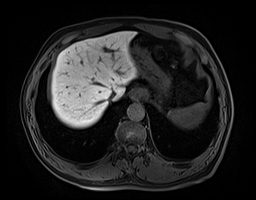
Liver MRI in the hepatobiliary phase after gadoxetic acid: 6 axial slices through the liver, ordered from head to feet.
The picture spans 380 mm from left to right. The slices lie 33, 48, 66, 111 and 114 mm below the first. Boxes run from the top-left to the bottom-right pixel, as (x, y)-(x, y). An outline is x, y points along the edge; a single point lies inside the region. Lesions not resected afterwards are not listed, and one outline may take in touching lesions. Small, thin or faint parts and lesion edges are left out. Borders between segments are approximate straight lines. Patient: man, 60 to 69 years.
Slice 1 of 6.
Cuts S1, S2, S4, S7 and S8.
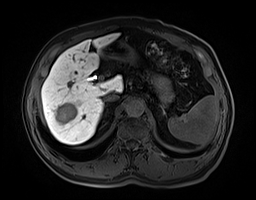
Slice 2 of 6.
Cuts S1, S3, S4, S7 and S8. Liver lesion at (56, 103)-(77, 124), in S7, measuring 37 mm on this slice, darker than the surrounding parenchyma.
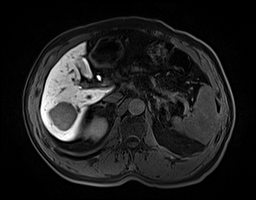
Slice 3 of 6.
Cuts S4, S5 and S6. Liver lesion at (49, 102)-(76, 131), located in S6, measuring 46 mm on this slice, hypointense relative to the liver.
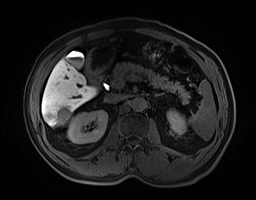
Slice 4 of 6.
Cuts S5 and S6. Liver lesion at (57, 107)-(70, 123), located in S6, longest diameter 27 mm here, hypointense to the surrounding liver.
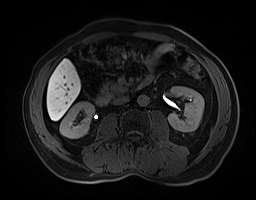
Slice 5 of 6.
Cuts S5 and S6.
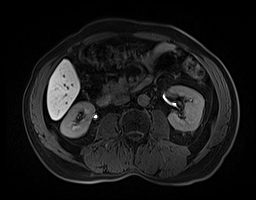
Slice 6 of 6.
Cuts S5 and S6.
Impression: liver lesion in S6, up to 46 mm across; later resected. Pathology after resection: hepatocellular carcinoma. Non-tumoral liver on pathology: hepatitis.